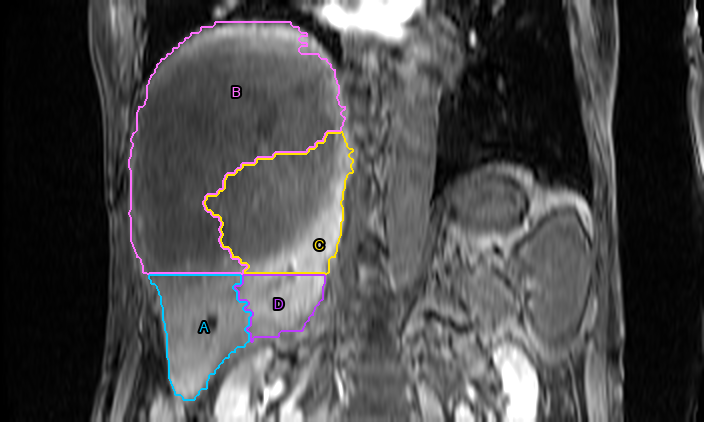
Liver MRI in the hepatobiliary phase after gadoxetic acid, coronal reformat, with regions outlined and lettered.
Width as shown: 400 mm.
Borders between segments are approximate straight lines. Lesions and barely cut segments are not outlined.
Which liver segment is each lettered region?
A: S5
B: S8
C: S7
D: S6